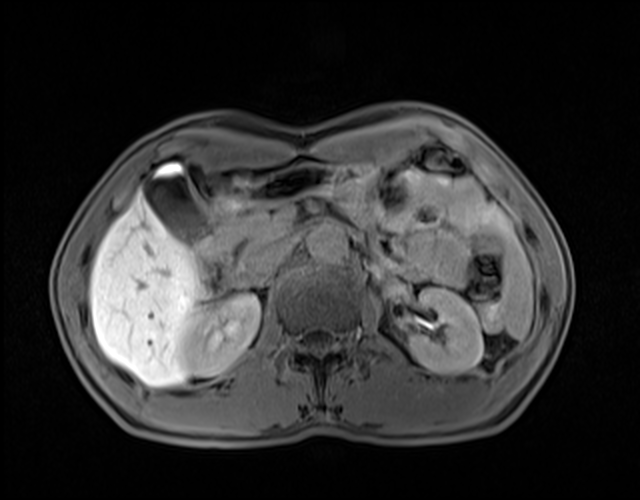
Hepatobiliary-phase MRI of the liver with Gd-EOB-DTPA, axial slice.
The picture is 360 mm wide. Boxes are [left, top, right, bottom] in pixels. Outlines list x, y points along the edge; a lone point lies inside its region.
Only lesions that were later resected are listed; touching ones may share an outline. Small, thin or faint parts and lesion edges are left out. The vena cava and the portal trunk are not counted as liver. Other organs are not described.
Liver: outline 140,190 159,221 199,256 207,272 205,281 213,294 211,301 201,306 183,336 181,359 191,372 191,379 177,387 146,385 131,371 114,365 96,343 86,301 94,252 106,230. The right paraspinal muscle group (erector spinae) is seen at outline 266,368 271,368 278,380 286,370 311,380 307,405 300,407 299,417 287,425 186,427 160,423 148,413 148,402 154,396 221,398 238,382. The left paraspinal muscle group (erector spinae) is seen at outline 372,362 383,362 423,380 432,388 477,382 487,390 487,405 479,415 447,425 400,427 346,419 342,410 326,399 326,386 342,368 353,368 362,378 367,378.
No lesion that was later resected is cut by this slice.